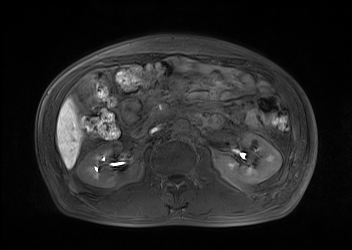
Gadoxetic acid (Gd-EOB-DTPA) enhanced liver MRI, hepatobiliary phase, transverse slice.
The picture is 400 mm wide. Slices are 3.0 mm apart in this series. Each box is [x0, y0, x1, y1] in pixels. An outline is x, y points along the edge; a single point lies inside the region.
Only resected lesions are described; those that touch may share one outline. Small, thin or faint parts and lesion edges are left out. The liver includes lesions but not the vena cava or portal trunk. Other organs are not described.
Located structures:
- Liver: outline 67,101 70,101 72,103 76,121 80,131 77,154 73,164 70,167 68,167 64,161 60,151 57,134 57,125 60,111
- Right paraspinal muscle group (erector spinae): (157, 204)
- Left paraspinal muscle group (erector spinae): (213, 201)